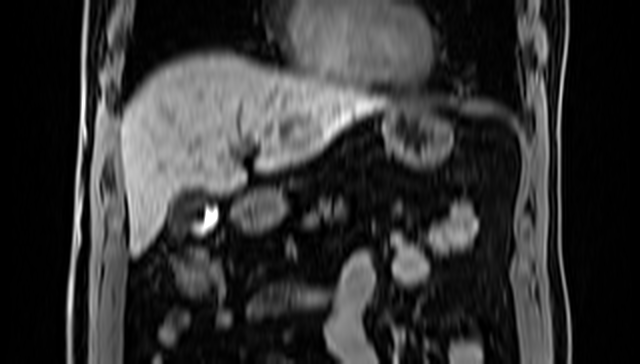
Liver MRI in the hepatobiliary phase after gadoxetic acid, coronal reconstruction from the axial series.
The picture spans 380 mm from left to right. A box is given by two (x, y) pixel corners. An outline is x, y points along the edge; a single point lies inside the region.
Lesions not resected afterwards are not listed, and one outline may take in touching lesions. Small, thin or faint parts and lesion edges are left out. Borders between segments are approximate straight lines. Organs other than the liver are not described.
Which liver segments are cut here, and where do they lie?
Segment II: outline (284, 76) (308, 76) (311, 81) (352, 86) (371, 96) (384, 96) (387, 104) (351, 120) (326, 146) (261, 146) (276, 119). Segment III occupies outline (262, 147) (321, 147) (321, 150) (310, 161) (293, 161) (290, 166) (279, 166) (276, 171) (259, 171) (256, 163). Segment IV occupies outline (198, 51) (231, 51) (253, 66) (283, 76) (281, 99) (265, 140) (244, 141) (242, 146) (233, 147) (231, 155) (245, 173) (245, 180) (232, 191) (181, 186) (178, 180) (174, 158) (182, 94) (180, 61) (184, 56) (196, 56). Segment V is seen at outline (173, 161) (181, 190) (167, 203) (159, 231) (147, 246) (140, 252) (131, 252) (124, 162). Segment VIII: outline (171, 61) (179, 61) (181, 77) (173, 160) (124, 161) (122, 122) (126, 107) (148, 77). Hepatic lesion: outline (281, 116) (310, 116) (323, 127) (323, 145) (310, 161) (283, 161) (280, 156) (266, 155) (268, 147) (278, 145) (274, 122), in segment II with extension into segment III, longest diameter 38 mm here.